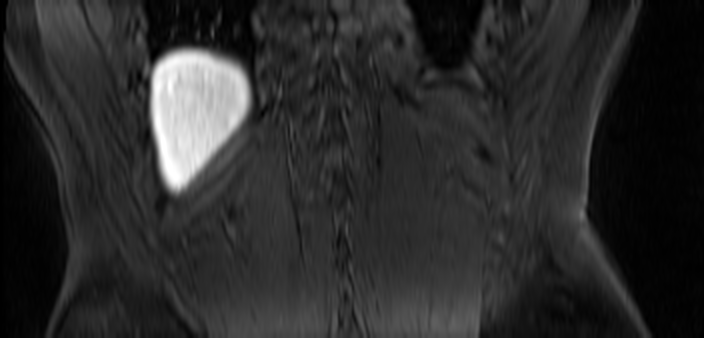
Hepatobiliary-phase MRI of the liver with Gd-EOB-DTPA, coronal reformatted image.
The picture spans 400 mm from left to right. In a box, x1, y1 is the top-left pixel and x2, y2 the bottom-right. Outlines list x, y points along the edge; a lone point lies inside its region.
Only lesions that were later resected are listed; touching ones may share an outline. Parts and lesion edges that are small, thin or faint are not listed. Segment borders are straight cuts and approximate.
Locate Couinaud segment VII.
x1=152 y1=48 x2=247 y2=126.
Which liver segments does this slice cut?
Couinaud segments VI and VII.
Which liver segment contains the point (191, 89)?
Couinaud segment VII.
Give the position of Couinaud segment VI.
x1=154 y1=127 x2=233 y2=189.